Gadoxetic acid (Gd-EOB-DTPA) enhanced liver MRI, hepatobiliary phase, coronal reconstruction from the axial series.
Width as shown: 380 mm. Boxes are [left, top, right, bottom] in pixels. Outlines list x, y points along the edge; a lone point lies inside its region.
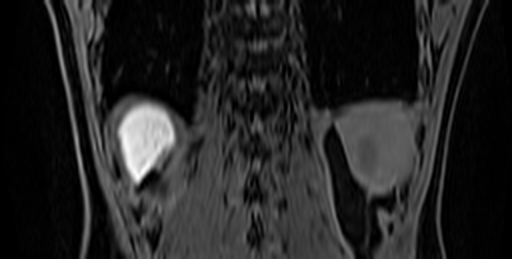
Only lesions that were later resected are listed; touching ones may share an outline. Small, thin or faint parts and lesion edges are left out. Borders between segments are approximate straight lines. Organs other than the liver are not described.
Segment VI is seen at outline 123,117 167,117 177,130 171,148 164,149 159,154 153,168 147,169 145,176 136,185 128,184 130,175 124,172 128,167 122,164 120,156 124,142 118,140 118,134. Segment VII occupies outline 137,105 158,105 167,116 120,116 127,109 135,109.